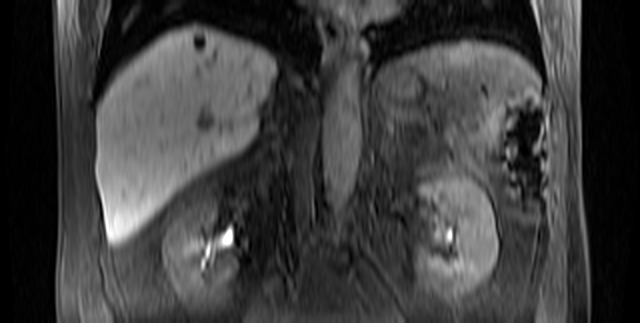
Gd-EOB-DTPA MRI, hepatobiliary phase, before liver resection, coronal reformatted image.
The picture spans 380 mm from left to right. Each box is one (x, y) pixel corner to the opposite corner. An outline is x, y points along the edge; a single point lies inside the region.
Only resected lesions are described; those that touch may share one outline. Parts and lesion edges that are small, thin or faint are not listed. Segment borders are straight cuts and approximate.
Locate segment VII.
Outline 189,25 220,30 223,35 232,35 234,40 248,40 250,45 264,50 273,61 273,79 265,99 104,100 118,71 140,56 143,50 149,50 154,41 161,40 169,30 186,30.
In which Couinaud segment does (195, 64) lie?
Segment VII.
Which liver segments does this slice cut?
Segments VI and VII.
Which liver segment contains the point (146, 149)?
Segment VI.
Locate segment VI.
Outline 103,101 263,104 247,145 192,176 136,231 122,241 111,241 96,175 96,117.